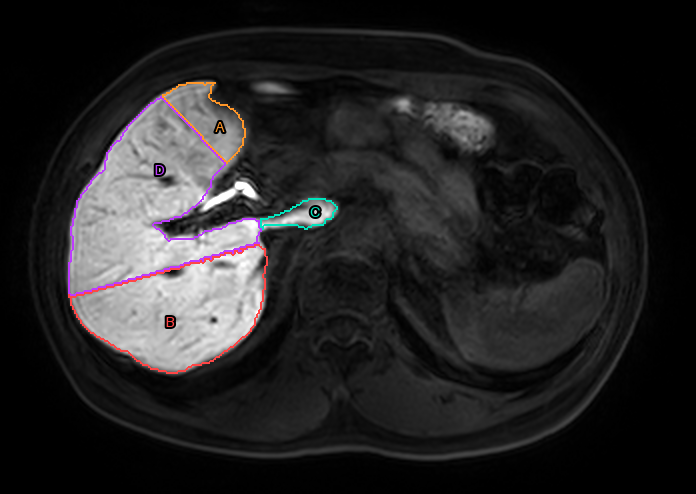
Hepatobiliary-phase MRI of the liver with Gd-EOB-DTPA, transverse slice, with regions outlined and lettered.
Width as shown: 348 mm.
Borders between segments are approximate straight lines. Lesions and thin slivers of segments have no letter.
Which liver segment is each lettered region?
A: segment IV (left medial section)
B: segment VI (right posterior section, inferior)
C: segment I (caudate lobe)
D: segment V (right anterior section, inferior)